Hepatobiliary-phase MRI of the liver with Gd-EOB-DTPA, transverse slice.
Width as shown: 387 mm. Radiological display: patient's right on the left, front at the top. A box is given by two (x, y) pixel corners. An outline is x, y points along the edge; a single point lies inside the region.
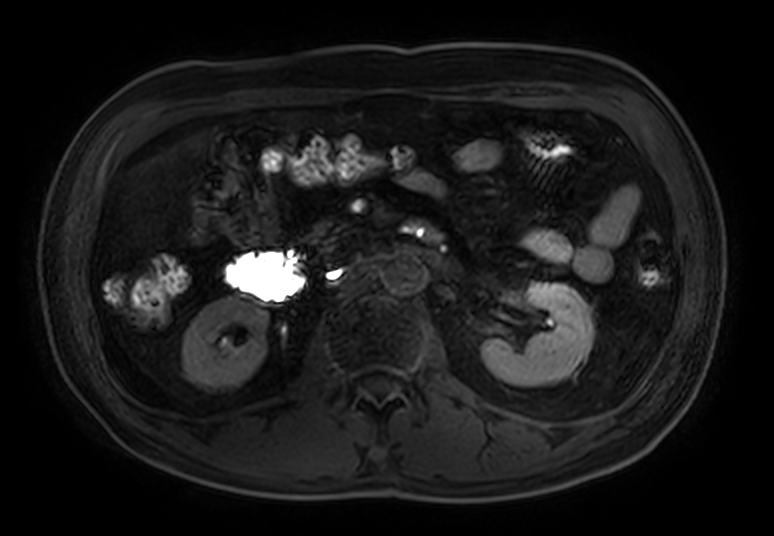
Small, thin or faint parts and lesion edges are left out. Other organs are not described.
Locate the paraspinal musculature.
The right paraspinal musculature occupies outline (310, 404) (335, 410) (342, 418) (350, 410) (363, 412) (363, 419) (369, 424) (369, 441) (357, 450) (355, 473) (260, 473) (222, 461) (210, 447) (212, 438) (236, 420) (277, 418) (284, 410). The left paraspinal musculature lies at outline (424, 388) (439, 390) (460, 406) (473, 408) (486, 422) (505, 420) (523, 424) (547, 442) (547, 457) (507, 473) (408, 473) (396, 446) (388, 439) (388, 422) (396, 410) (408, 414) (427, 412) (430, 402) (424, 397).